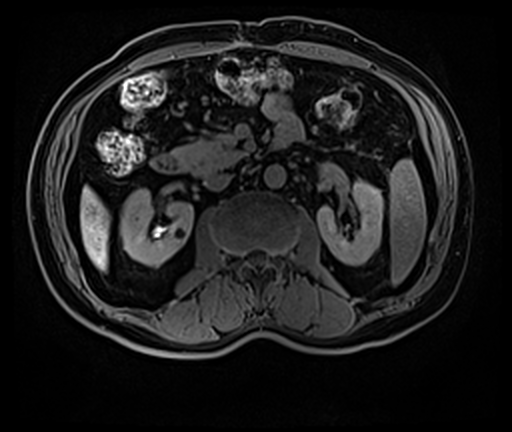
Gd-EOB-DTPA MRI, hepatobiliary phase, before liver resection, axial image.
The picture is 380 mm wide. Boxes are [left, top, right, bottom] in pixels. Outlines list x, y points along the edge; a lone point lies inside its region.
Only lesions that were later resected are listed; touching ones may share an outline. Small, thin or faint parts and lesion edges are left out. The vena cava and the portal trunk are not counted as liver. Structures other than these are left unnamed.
{"liver": "outline 84,188 89,188 95,194 107,214 107,241 105,242 107,263 105,269 100,269 90,259 84,245 82,224 80,223 80,200", "spleen": "outline 402,162 411,164 413,175 421,190 423,249 421,257 411,266 403,281 399,285 394,285 390,281 392,184 394,174", "right paraspinal muscle group": "outline 216,276 229,276 232,282 247,284 253,292 253,303 237,327 227,331 214,329 217,339 174,339 154,325 152,320 160,312 182,300 195,298 196,294", "left paraspinal muscle group": "outline 290,276 303,278 310,284 319,284 342,300 347,300 353,312 351,327 335,337 316,337 299,327 282,323 274,313 274,308 266,301 266,286 272,280 289,280"}
No resected lesion lies on this slice.